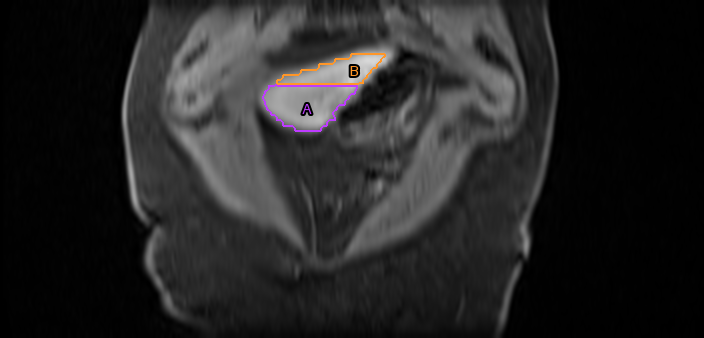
Liver MRI in the hepatobiliary phase after gadoxetic acid, coronal reconstruction from the axial series, with regions outlined and lettered.
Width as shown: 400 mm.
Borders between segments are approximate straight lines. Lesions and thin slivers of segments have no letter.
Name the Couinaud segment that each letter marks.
A: segment III (left lateral section, inferior)
B: segment II (left lateral section, superior)